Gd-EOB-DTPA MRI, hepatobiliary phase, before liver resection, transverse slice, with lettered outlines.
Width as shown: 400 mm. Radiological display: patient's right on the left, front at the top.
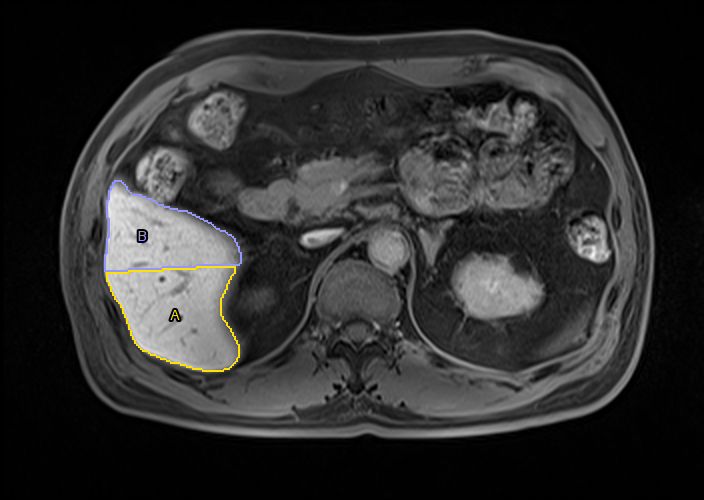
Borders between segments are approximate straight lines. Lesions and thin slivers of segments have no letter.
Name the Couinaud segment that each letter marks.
A: Couinaud segment VI
B: Couinaud segment V